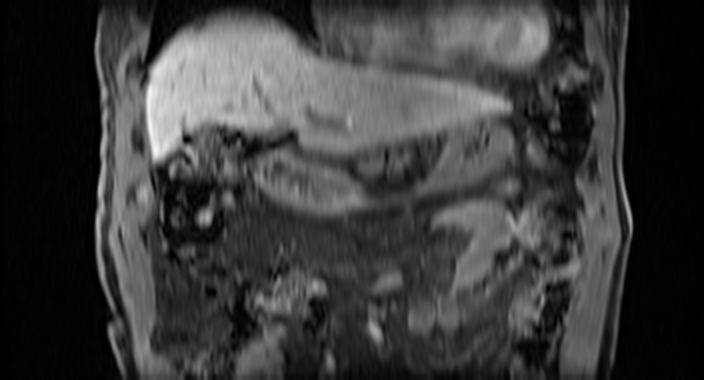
Gadoxetic acid (Gd-EOB-DTPA) enhanced liver MRI, hepatobiliary phase, coronal reformat.
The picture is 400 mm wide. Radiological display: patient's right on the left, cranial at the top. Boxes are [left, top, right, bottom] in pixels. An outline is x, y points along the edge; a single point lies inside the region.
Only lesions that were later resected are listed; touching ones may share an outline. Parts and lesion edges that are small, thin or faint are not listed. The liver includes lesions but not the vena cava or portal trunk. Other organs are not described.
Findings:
- Liver: outline 212,11 263,11 303,53 337,69 472,79 481,90 506,95 511,109 446,131 397,136 342,157 301,152 300,126 255,131 211,120 208,126 183,126 177,146 153,157 144,109 150,64 179,26
This slice passes through no resected lesion.